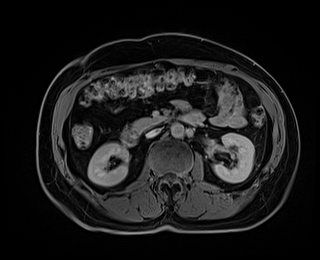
Liver MRI in the hepatobiliary phase after gadoxetic acid, axial image.
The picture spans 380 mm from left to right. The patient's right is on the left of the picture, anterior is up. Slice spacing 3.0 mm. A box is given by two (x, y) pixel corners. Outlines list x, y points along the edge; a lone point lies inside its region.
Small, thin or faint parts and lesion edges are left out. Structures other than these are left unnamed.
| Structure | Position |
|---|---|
| right back muscle group (paraspinal) | outline (145, 189) (150, 189) (155, 196) (160, 192) (165, 193) (167, 196) (164, 209) (155, 217) (144, 217) (139, 221) (124, 219) (112, 213) (104, 204) (105, 201) (111, 198) (128, 197) (140, 190) |
| left back muscle group (paraspinal) | outline (192, 189) (199, 190) (205, 194) (229, 196) (234, 203) (234, 207) (231, 212) (214, 218) (199, 218) (197, 216) (182, 215) (179, 213) (177, 203) (173, 200) (173, 197) (178, 192) (187, 194) |